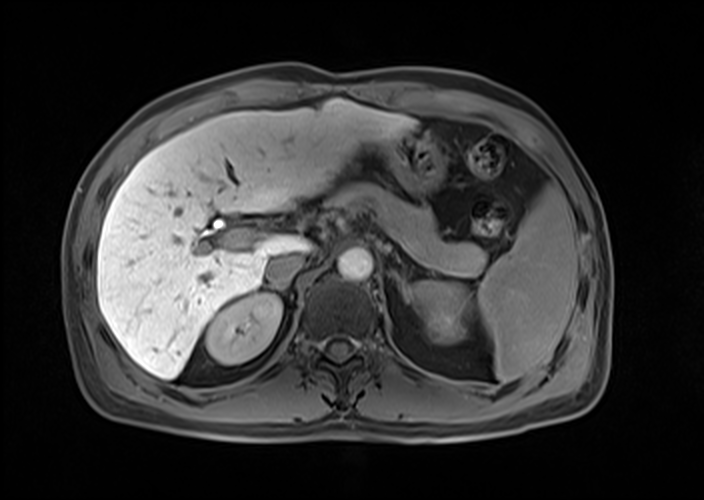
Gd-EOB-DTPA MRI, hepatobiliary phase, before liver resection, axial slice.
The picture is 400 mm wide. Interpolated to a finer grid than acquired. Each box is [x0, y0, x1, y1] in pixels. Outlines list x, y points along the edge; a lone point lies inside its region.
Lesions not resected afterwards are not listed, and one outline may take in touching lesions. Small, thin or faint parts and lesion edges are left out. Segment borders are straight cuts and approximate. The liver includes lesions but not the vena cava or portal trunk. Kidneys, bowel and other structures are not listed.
The liver lies at outline 330,98 405,114 417,120 417,129 358,143 319,193 298,195 285,211 214,209 195,240 196,254 210,248 255,252 270,234 303,234 313,251 270,255 257,289 228,299 215,312 173,379 148,373 122,347 98,305 98,242 118,188 156,146 214,116 317,108. Spleen: outline 418,282 457,284 463,288 463,297 455,305 448,305 443,309 432,309 424,303 421,297 416,295 416,284 and outline 546,192 561,202 571,234 571,299 557,335 523,371 504,375 498,371 496,330 482,313 482,282 502,258 512,255 526,218.